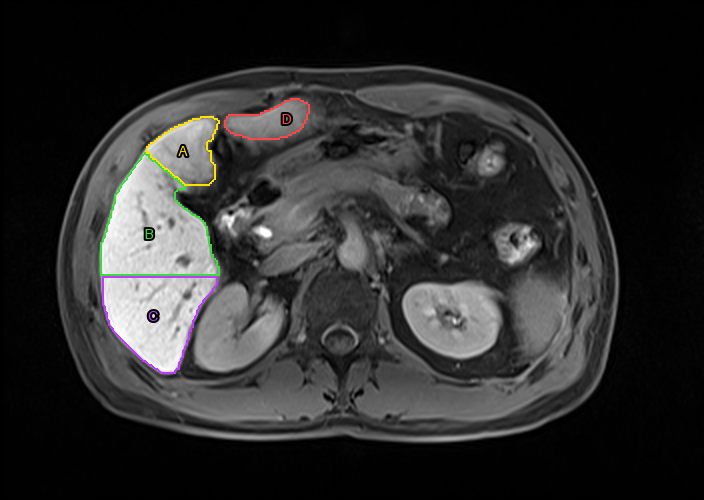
Liver MRI in the hepatobiliary phase after gadoxetic acid, axial image, with regions outlined and lettered.
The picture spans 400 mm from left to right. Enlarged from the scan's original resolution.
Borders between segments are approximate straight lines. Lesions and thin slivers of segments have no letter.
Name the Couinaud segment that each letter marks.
A: Couinaud segment IV
B: Couinaud segment V
C: Couinaud segment VI
D: Couinaud segment III